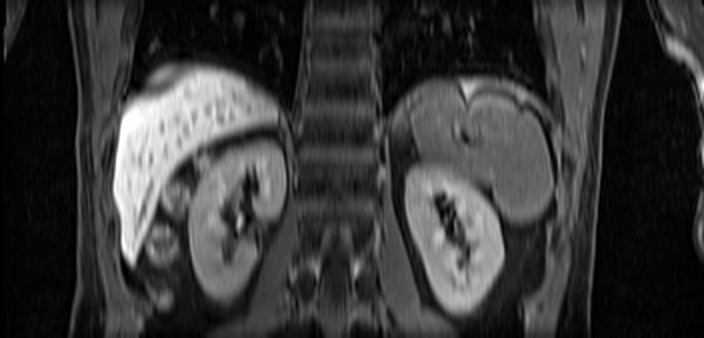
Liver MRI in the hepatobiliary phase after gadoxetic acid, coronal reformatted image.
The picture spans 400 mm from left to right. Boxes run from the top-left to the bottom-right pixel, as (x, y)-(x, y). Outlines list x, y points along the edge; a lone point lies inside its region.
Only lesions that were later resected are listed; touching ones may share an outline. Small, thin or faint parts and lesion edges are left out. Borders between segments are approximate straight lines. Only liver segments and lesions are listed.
Segment 6 lies at (144, 165). Segment 7: (197, 101).
This slice passes through no resected lesion.